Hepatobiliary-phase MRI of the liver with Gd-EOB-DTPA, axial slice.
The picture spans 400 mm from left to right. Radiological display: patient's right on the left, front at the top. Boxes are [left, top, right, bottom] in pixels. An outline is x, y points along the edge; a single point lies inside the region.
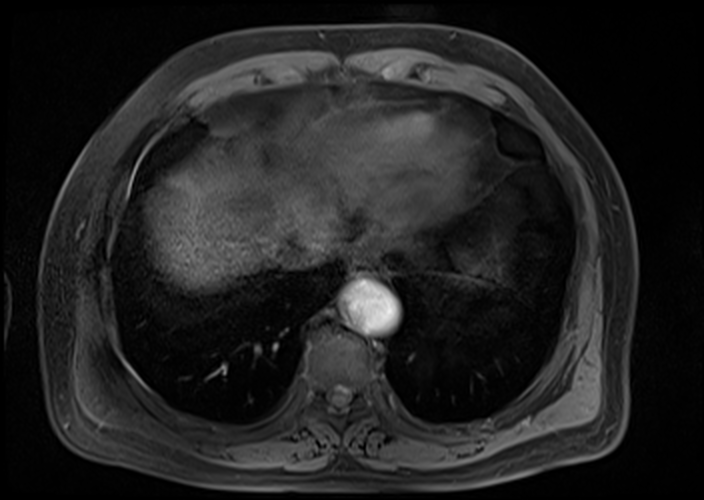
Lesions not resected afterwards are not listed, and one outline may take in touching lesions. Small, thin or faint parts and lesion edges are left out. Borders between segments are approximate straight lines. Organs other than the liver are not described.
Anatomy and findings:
- Segment II (left lateral section, superior): (324, 215)
- Segment IV (left medial section): (255, 178)
- Segment VIII (right anterior section, superior): (198, 236)